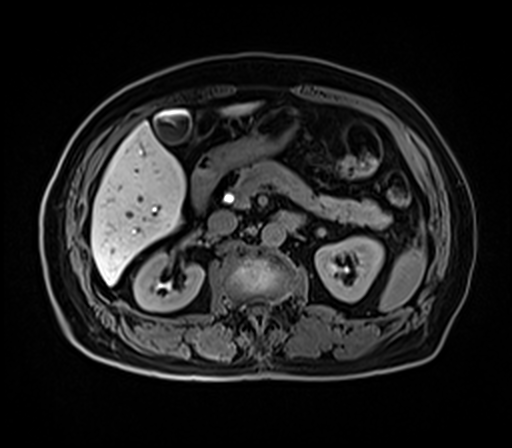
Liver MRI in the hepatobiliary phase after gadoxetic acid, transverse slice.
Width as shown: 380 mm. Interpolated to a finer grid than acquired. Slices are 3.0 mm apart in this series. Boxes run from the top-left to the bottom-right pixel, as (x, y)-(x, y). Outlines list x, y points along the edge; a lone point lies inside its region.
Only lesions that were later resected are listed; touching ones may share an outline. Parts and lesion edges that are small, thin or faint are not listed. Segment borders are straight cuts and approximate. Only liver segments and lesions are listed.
{"segment 3": "outline (238, 104) (255, 104) (255, 107) (253, 109) (250, 109) (249, 111) (246, 111) (245, 113) (238, 113) (237, 115) (230, 115) (229, 113) (224, 113) (224, 108) (229, 108) (230, 106) (237, 106)", "segment 5": "outline (144, 122) (149, 124) (155, 139) (175, 158) (183, 172) (185, 191) (179, 213) (94, 209) (96, 194) (114, 154) (122, 142)", "segment 6": "outline (94, 210) (179, 214) (179, 221) (171, 231) (142, 247) (123, 266) (119, 277) (110, 285) (102, 277) (92, 251)"}
No lesion that was later resected is cut by this slice.